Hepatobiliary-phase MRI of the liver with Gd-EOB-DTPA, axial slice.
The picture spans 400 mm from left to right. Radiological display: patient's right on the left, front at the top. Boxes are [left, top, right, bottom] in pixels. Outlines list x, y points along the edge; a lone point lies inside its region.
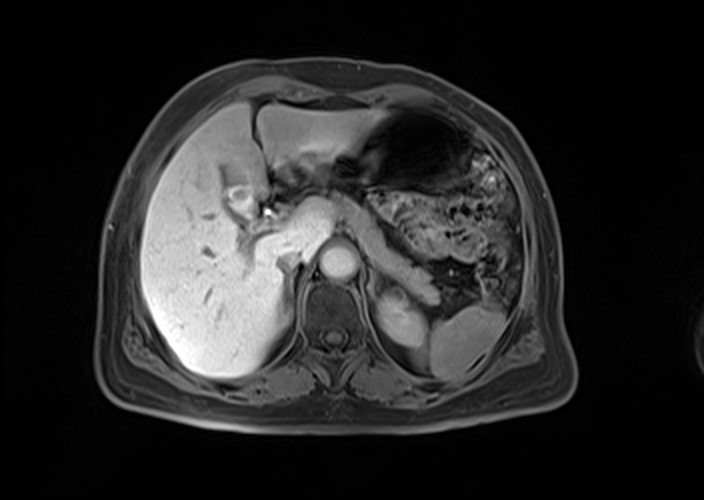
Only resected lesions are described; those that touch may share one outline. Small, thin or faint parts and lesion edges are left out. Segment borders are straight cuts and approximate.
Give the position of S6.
Outline 202,258 275,258 275,265 283,274 281,327 261,365 241,377 216,379 190,371 162,339 140,291 140,260.
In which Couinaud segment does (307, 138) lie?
S3.
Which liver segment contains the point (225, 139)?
S4.
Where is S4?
Outline 238,100 249,104 251,139 265,164 257,183 238,175 229,165 220,165 216,177 205,163 180,149 186,136 195,132 218,108.
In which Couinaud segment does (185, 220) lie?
S5.
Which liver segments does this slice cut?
S1, S3, S4, S5 and S6.